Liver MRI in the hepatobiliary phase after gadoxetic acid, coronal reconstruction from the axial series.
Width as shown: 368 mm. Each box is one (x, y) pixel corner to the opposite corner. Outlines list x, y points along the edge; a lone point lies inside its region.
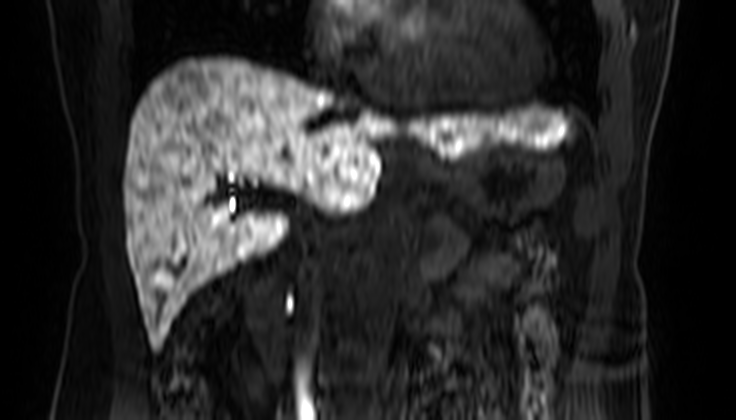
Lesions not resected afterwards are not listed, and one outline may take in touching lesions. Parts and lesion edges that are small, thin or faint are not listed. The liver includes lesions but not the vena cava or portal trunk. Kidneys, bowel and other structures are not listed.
On this slice:
- Liver: outline 187,56 244,56 302,80 329,101 321,113 325,124 376,112 407,130 379,141 377,190 362,207 334,210 306,187 217,183 217,198 233,212 284,216 283,238 274,247 255,247 250,259 237,259 234,271 195,283 163,346 151,347 124,234 132,109 157,76 and outline 531,104 543,108 574,104 561,118 577,122 563,127 565,138 546,151 531,147 522,139 503,139 500,143 469,147 470,155 443,155 415,135 414,125 406,122 446,116 449,112 457,116 496,116 499,112 518,112
- Spleen: outline 581,188 590,188 595,193 597,217 595,230 597,234 591,235 588,239 583,239 576,234 578,225 574,222 574,209 578,206 578,193